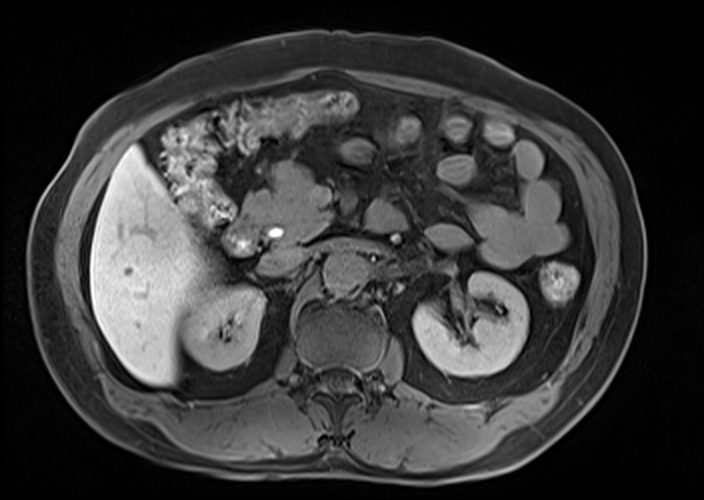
Liver MRI in the hepatobiliary phase after gadoxetic acid, transverse slice.
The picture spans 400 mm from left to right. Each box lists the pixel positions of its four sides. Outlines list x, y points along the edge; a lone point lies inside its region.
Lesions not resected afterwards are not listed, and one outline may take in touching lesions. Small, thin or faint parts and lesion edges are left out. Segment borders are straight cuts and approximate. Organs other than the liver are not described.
Anatomy and findings:
- Segment V (right anterior section, inferior): outline (132, 144) (139, 146) (145, 165) (163, 186) (187, 226) (199, 270) (189, 291) (92, 295) (90, 256) (98, 214) (112, 174)
- Segment VI (right posterior section, inferior): outline (166, 292) (189, 292) (189, 295) (173, 326) (173, 379) (169, 383) (150, 383) (134, 375) (114, 351) (98, 323) (92, 296)